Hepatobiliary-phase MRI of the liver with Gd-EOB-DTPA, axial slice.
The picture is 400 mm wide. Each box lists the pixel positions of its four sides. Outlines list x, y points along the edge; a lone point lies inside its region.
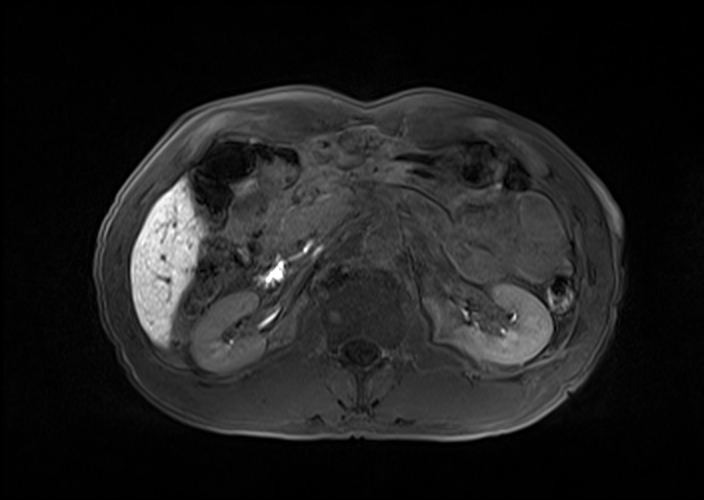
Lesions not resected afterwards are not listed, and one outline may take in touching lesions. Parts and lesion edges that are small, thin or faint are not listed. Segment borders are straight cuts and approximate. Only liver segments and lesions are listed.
Couinaud segment V: (172, 225). Couinaud segment VI lies at (158, 283).
No lesion that was later resected is cut by this slice.